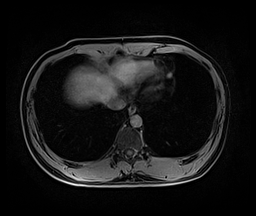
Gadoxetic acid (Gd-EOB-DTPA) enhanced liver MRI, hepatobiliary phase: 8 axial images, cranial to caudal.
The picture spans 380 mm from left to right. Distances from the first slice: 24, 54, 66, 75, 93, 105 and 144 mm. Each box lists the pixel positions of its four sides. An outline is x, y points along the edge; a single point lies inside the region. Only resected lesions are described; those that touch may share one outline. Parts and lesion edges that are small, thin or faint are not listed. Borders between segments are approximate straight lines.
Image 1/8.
Seen here: segments 2, 4 and 8.
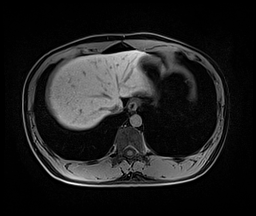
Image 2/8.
Seen here: segments 1, 2, 4, 7 and 8.
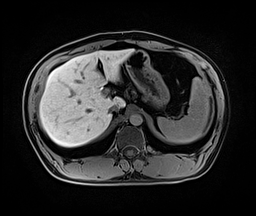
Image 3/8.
Seen here: segments 1, 3, 4, 7 and 8.
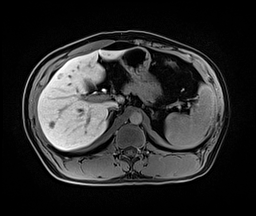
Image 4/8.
Seen here: segments 1, 3, 4, 5 and 6. Liver lesion 1 at left=57, top=73, right=62, bottom=78, located in segment 5, longest diameter 11 mm here. Liver lesion 2 at left=49, top=121, right=54, bottom=128, in segment 6, measuring 12 mm on this slice, hypointense to the surrounding liver.
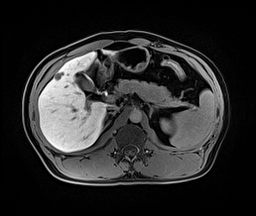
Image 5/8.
Seen here: segments 3, 4, 5 and 6. Liver lesion 1 at left=55, top=72, right=63, bottom=80, in segment 5, 17 mm across on this slice, hypointense relative to the liver.
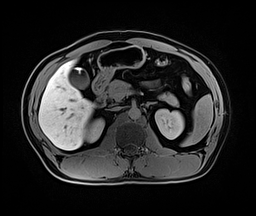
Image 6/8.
Seen here: segments 5 and 6.
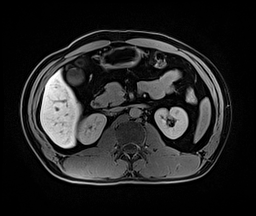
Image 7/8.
Seen here: segments 5 and 6.
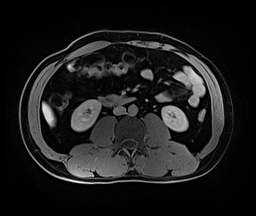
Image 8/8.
Seen here: segment 6.
Summary: liver lesion 1 in segment 5, up to 17 mm across; liver lesion 2 in segment 6, up to 12 mm across; later resected.